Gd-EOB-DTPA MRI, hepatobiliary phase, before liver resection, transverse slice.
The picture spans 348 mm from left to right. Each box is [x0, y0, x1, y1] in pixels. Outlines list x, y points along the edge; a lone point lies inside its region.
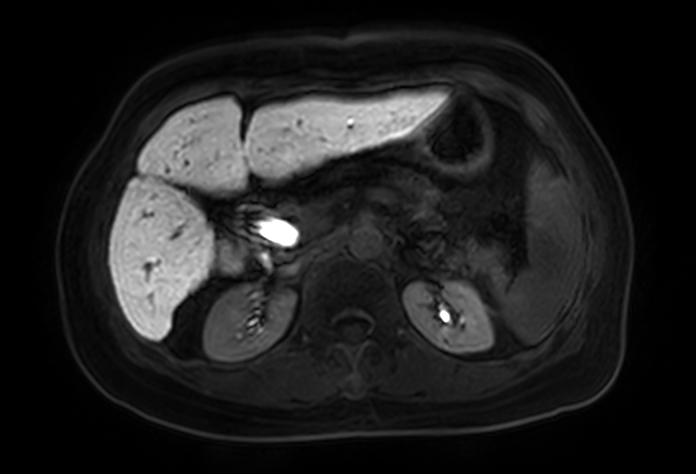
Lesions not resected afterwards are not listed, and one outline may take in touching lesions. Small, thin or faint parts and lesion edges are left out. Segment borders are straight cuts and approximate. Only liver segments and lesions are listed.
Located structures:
- Segment III: outline 438,88 447,90 447,103 399,137 328,155 283,177 262,177 246,169 242,144 254,114 262,108 306,98 369,100
- Segment IV: outline 212,98 231,98 239,108 245,183 235,193 206,193 166,125 176,112
- Segment V: outline 164,124 203,191 177,183 167,185 181,190 205,216 215,234 215,253 211,259 110,259 110,230 122,196 128,184 142,175 138,158
- Segment VI: outline 110,260 209,260 209,267 199,283 173,308 167,333 152,339 142,335 126,317 116,295
No resected lesion lies on this slice.